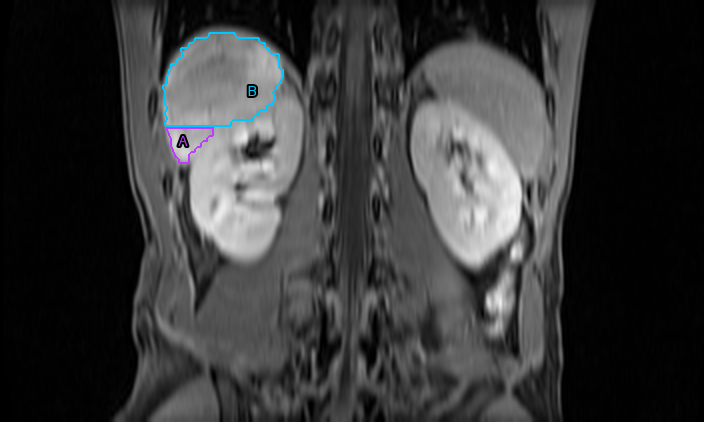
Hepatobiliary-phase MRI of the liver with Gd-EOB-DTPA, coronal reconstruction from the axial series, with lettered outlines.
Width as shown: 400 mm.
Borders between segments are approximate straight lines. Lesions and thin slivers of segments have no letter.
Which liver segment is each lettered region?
A: segment VI
B: segment VII